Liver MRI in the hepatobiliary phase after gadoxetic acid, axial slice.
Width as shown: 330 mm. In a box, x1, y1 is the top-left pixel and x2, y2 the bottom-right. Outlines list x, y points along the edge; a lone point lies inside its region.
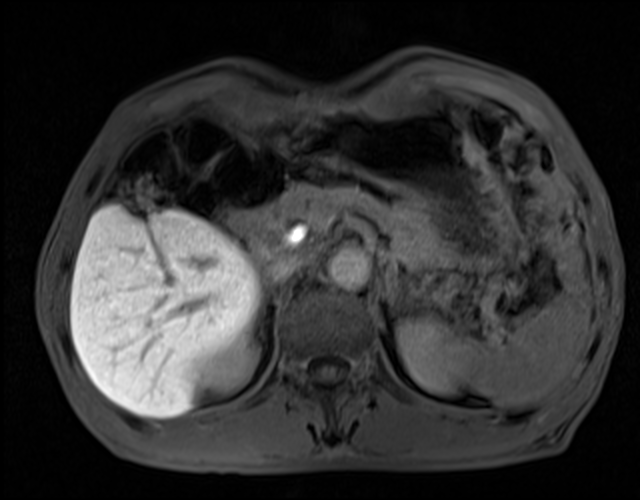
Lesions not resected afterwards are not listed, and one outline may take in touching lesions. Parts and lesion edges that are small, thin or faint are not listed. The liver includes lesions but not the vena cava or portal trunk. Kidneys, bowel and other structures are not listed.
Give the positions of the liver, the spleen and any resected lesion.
The liver is seen at x1=70 y1=204 x2=261 y2=419. The spleen is seen at x1=474 y1=296 x2=587 y2=405.
No lesion that was later resected is cut by this slice.